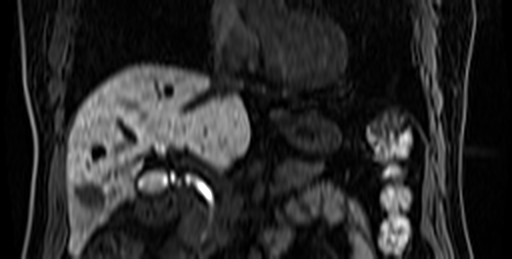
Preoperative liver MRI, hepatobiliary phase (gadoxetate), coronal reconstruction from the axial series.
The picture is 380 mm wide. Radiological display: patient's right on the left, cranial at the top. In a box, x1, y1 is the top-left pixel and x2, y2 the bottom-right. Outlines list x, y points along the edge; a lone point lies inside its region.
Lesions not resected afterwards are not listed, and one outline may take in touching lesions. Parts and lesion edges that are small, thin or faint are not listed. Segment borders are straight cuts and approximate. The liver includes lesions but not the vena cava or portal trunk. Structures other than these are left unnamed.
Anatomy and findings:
- Liver: outline 130,65 177,65 206,77 207,87 195,98 198,105 236,93 247,114 249,144 224,169 205,161 191,145 144,149 141,168 133,179 133,197 119,201 93,227 79,253 73,254 66,184 72,126 86,98
- Lesion: x1=74 y1=182 x2=105 y2=213; in S5; 28 mm across on this slice; hypointense to the surrounding liver